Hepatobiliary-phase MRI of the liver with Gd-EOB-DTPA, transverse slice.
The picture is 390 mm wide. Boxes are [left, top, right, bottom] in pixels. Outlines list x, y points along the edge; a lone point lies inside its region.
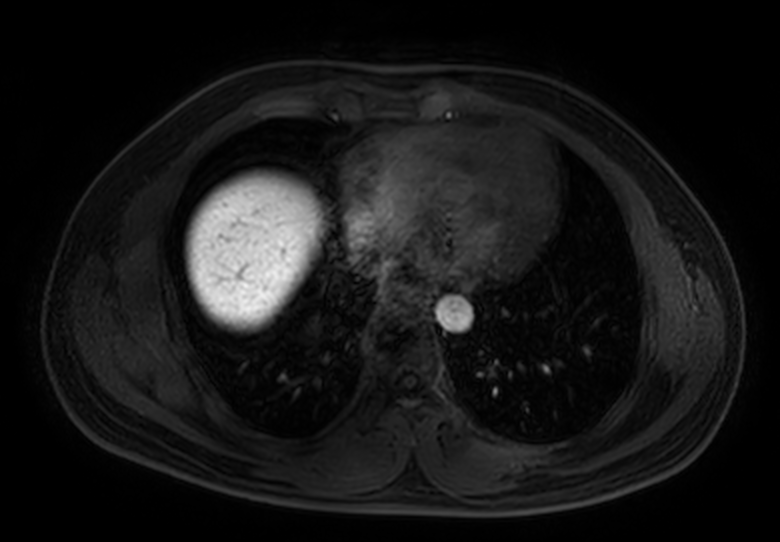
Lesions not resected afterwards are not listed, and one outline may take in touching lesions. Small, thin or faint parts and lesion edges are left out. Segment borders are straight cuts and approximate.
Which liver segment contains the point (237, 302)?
Segment VII.
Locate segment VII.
Outline 302,264 307,267 297,285 253,325 232,327 214,321 204,311 194,289 196,284.
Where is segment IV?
Outline 258,176 289,176 290,178 299,180 313,196 313,201 315,202 315,215 306,211 303,207 300,207 295,201 292,201 277,189 274,189 269,183 266,183.
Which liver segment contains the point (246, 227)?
Segment VIII.
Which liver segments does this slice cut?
Segments IV, VII and VIII.